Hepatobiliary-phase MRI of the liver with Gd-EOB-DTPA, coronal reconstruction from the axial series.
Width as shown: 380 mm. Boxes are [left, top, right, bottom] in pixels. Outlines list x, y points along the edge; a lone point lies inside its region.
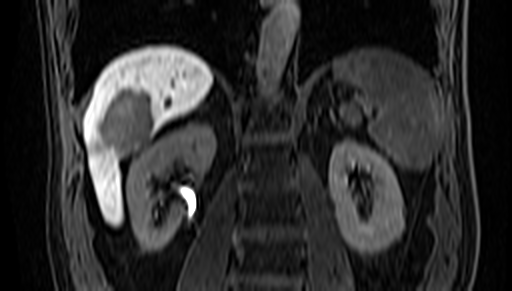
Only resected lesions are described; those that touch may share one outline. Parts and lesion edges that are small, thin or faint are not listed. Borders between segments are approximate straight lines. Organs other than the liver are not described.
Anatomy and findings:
- Segment VI (right posterior section, inferior): outline 89,105 195,105 185,116 167,120 151,140 145,140 139,146 136,153 124,153 122,157 117,158 121,191 119,221 106,221 94,188 88,146 84,136 84,118
- Segment VII (right posterior section, superior): [90, 44, 211, 104]
- Liver lesion: [100, 89, 153, 153]; located in segment VI, extending into segment VII; measuring 52 mm on this slice; hypointense relative to the liver